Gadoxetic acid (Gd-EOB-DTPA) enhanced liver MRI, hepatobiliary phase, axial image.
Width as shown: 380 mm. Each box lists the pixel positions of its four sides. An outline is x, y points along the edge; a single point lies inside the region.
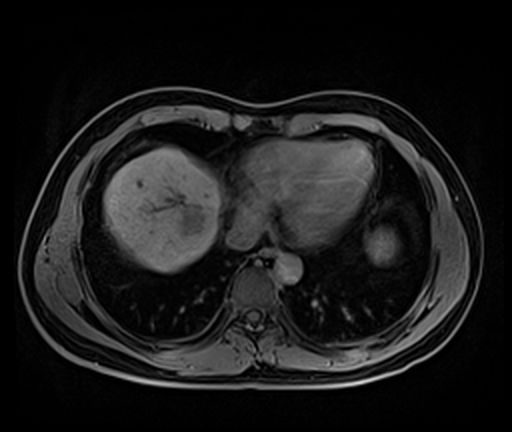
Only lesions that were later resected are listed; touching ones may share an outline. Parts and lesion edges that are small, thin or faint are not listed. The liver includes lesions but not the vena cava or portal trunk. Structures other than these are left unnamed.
The liver lies at left=104, top=146, right=221, bottom=271 and left=368, top=228, right=395, bottom=263. Lesion: left=180, top=202, right=205, bottom=237, longest diameter 27 mm here, hypointense to the surrounding liver.